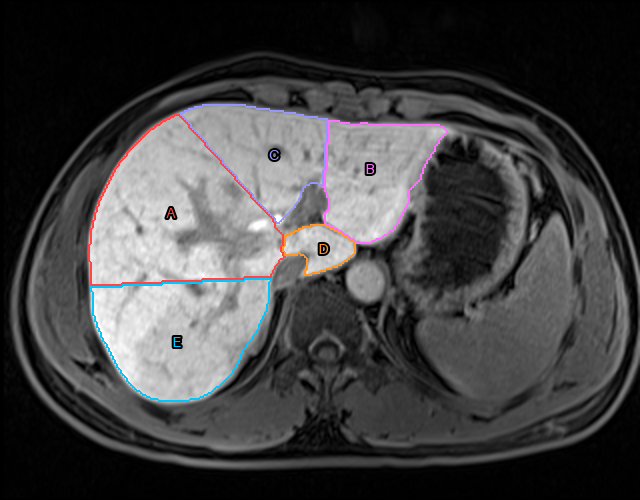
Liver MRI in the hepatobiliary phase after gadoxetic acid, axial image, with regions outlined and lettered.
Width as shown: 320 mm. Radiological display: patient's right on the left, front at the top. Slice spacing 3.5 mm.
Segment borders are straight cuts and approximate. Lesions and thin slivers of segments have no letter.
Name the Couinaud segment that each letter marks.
A: segment VIII (right anterior section, superior)
B: segment II (left lateral section, superior)
C: segment IV (left medial section)
D: segment I (caudate lobe)
E: segment VII (right posterior section, superior)